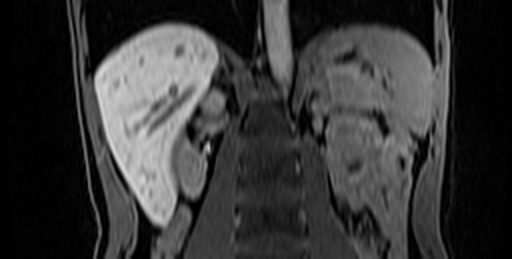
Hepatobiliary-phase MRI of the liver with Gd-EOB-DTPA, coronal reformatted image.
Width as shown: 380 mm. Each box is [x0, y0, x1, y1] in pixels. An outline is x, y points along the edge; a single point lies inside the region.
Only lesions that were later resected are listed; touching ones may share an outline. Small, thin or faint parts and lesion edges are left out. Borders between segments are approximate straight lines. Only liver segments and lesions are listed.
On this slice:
- Segment VI: [98, 97, 197, 226]
- Segment VII: [96, 24, 217, 96]
No resected lesion lies on this slice.